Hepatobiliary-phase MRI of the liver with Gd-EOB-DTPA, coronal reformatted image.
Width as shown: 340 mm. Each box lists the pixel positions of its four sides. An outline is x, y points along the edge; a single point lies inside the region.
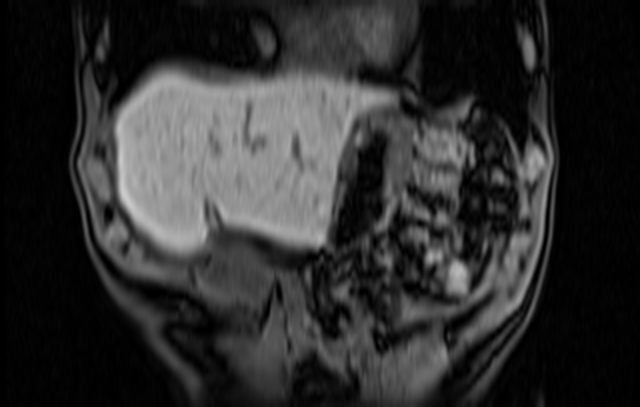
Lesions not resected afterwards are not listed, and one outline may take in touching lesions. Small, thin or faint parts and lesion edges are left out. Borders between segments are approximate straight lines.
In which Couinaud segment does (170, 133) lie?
S4.
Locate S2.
left=222, top=73, right=393, bottom=152.
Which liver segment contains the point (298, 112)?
S2.
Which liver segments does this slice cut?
S2, S3 and S4.
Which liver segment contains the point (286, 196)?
S3.